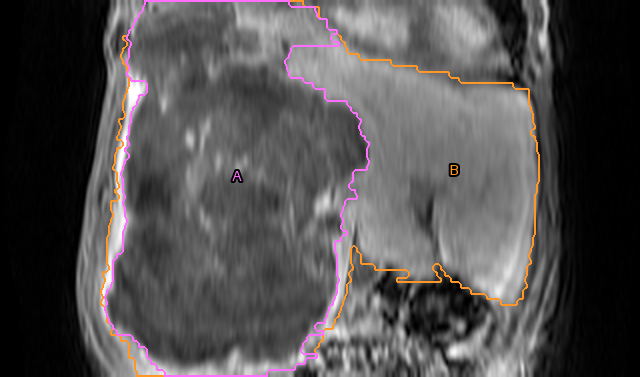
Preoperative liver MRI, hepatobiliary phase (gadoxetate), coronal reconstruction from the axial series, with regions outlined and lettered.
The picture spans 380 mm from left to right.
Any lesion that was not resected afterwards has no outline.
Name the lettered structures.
A: focal liver lesion (later resected)
B: liver